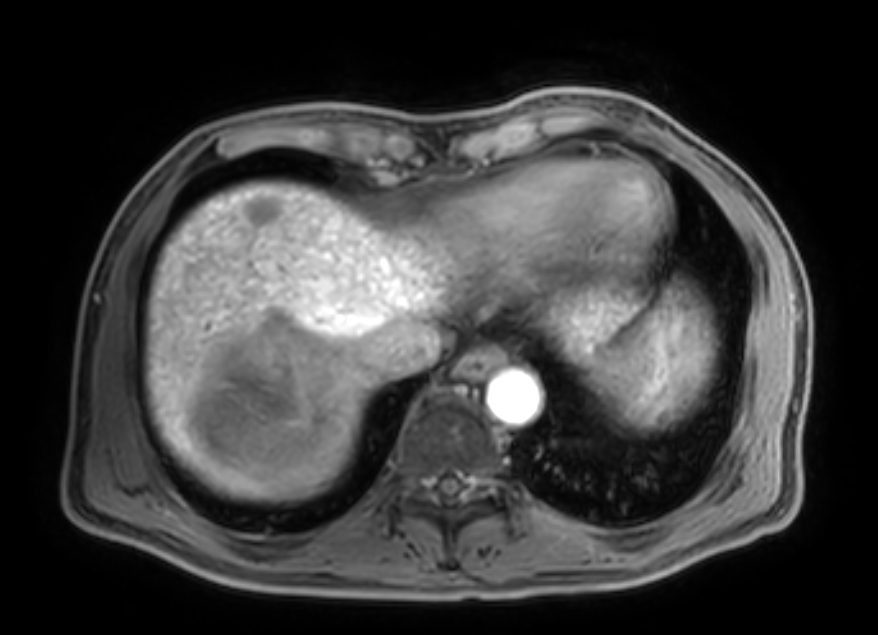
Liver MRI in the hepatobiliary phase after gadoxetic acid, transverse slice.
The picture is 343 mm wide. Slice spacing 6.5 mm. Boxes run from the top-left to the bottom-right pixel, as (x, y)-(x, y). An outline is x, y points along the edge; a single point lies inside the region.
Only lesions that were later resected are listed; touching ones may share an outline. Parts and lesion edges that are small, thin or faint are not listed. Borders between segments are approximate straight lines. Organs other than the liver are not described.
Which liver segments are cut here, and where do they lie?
Couinaud segment II occupies outline (409, 225) (430, 230) (445, 255) (447, 289) (429, 308) (403, 306) (390, 229) and outline (596, 276) (641, 281) (654, 288) (655, 294) (626, 328) (578, 359) (567, 359) (548, 307) (548, 294) (584, 277). Couinaud segment IV occupies outline (255, 183) (292, 184) (335, 196) (375, 230) (382, 232) (387, 226) (403, 307) (386, 317) (378, 312) (324, 259) (238, 190). Couinaud segment VII is seen at outline (145, 339) (359, 355) (376, 371) (378, 387) (358, 415) (353, 452) (342, 473) (311, 495) (285, 503) (244, 502) (214, 488) (179, 463) (160, 437) (149, 400). Couinaud segment VIII occupies outline (233, 188) (384, 315) (375, 327) (353, 338) (359, 354) (145, 338) (151, 273) (165, 239) (194, 206). Focal liver lesion 1 is seen at outline (269, 309) (355, 339) (359, 358) (378, 375) (376, 391) (361, 402) (353, 452) (325, 480) (305, 491) (265, 491) (228, 476) (197, 452) (182, 426) (185, 400) (208, 370) (212, 350) (225, 340) (251, 338) (259, 317), lying in Couinaud segment VII, partly also Couinaud segment VIII, longest diameter 79 mm here, darker than the surrounding parenchyma. Focal liver lesion 2 lies at outline (260, 196) (278, 196) (285, 203) (283, 214) (276, 221) (267, 225) (257, 225) (247, 215) (249, 205), located in Couinaud segment IV, partly also Couinaud segment VIII, measuring 16 mm on this slice, darker than the surrounding parenchyma.